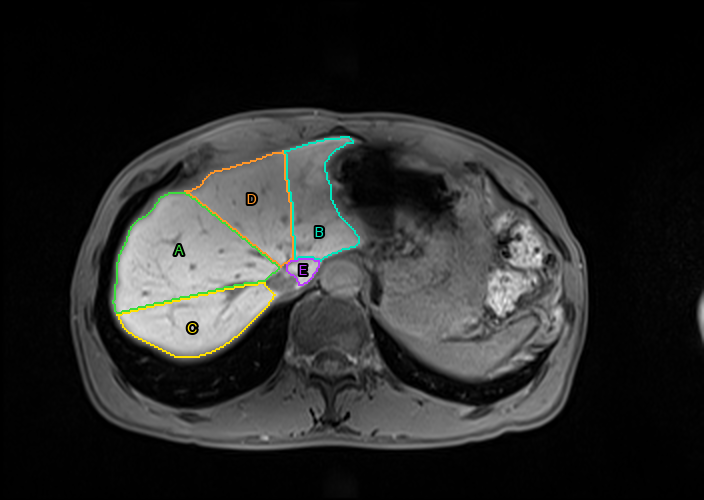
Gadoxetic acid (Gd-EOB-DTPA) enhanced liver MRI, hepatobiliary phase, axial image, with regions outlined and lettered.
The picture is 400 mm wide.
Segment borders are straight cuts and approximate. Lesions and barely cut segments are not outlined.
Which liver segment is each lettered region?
A: segment VIII
B: segment II
C: segment VII
D: segment IV
E: segment I